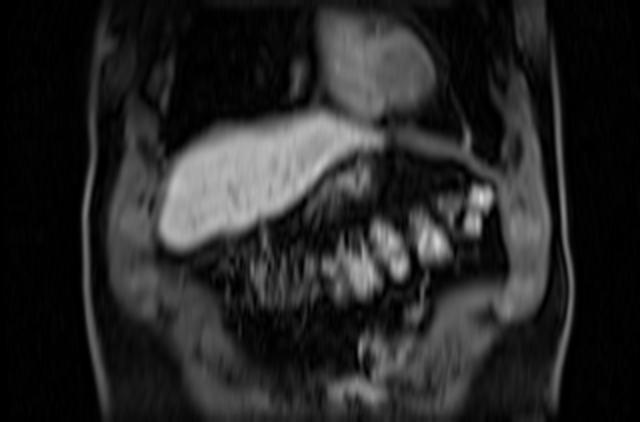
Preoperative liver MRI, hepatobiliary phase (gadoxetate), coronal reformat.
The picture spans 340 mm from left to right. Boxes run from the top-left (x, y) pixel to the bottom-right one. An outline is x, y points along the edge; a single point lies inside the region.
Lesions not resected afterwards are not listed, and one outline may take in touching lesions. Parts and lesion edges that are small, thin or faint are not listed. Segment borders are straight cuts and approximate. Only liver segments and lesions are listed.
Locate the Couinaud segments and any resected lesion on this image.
Segment II lies at outline 315,112 322,112 325,119 346,119 349,125 368,125 371,132 377,133 377,143 355,144 352,151 343,151 320,171 262,170 280,136 280,126 288,125 291,119 312,119. Segment III: outline 261,171 318,171 319,176 300,197 285,203 282,210 273,210 270,217 255,217 252,223 241,223 237,230 236,225 252,202. Segment IV lies at outline 269,125 279,126 279,136 235,229 215,230 200,243 167,243 162,212 178,159 193,145 204,145 207,138 224,138 227,132 266,132.